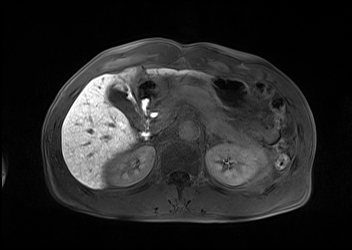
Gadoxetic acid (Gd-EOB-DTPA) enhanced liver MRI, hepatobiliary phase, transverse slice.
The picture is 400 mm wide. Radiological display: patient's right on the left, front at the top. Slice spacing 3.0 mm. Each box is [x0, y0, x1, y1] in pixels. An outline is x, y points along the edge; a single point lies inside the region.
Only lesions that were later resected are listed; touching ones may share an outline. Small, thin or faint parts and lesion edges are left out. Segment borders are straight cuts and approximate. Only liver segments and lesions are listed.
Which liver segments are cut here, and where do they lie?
Segment 3 lies at outline 149,68 193,69 194,70 197,70 212,75 214,76 214,78 201,79 197,77 194,77 190,75 185,75 184,74 181,75 153,75 148,73 145,70. Segment 4: outline 132,66 141,66 141,69 136,74 133,79 126,84 121,82 115,82 110,86 103,77 103,74 120,73 125,68. Segment 5 is seen at outline 99,75 102,75 103,79 109,86 107,90 108,102 125,116 136,132 136,141 129,148 64,118 87,83. Segment 6 occupies outline 64,119 126,147 126,150 111,158 105,165 102,173 106,185 103,189 87,187 86,185 80,182 67,167 61,145 61,128.
This slice passes through no resected lesion.